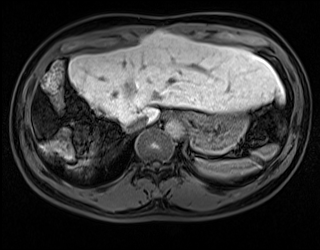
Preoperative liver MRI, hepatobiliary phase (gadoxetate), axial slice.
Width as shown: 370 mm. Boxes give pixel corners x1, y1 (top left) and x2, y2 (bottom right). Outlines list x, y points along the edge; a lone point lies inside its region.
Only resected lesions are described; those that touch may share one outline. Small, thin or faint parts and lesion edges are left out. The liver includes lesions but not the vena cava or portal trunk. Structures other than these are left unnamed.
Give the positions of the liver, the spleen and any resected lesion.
The liver lies at outline 158,30 182,36 197,43 242,50 262,59 277,74 284,99 278,102 274,95 267,102 258,105 227,110 150,104 159,110 159,116 154,121 148,123 145,116 138,116 128,122 122,122 117,117 108,116 94,106 71,81 69,64 74,58 134,47 143,38. The spleen occupies outline 197,159 203,160 209,163 219,163 226,161 251,161 256,166 253,168 248,168 245,170 228,174 215,173 197,163 and outline 274,146 276,146 276,149 271,154 270,154 266,157 263,157 260,154 259,154 259,153 257,151 268,150 269,149 272,148.